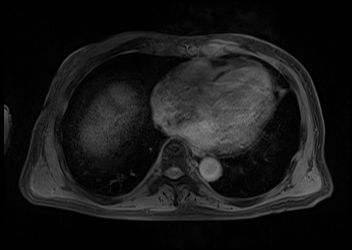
Hepatobiliary-phase MRI of the liver with Gd-EOB-DTPA, axial slice.
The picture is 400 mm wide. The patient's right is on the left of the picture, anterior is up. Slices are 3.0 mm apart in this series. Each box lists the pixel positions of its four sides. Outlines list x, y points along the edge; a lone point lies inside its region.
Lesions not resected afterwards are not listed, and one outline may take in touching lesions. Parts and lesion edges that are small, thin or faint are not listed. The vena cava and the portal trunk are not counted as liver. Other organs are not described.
The liver is seen at outline (113, 87) (119, 87) (133, 96) (138, 107) (138, 119) (134, 125) (131, 126) (120, 146) (110, 151) (101, 151) (98, 146) (85, 134) (85, 126) (87, 124) (85, 122) (85, 118) (96, 99).
This slice passes through no resected lesion.